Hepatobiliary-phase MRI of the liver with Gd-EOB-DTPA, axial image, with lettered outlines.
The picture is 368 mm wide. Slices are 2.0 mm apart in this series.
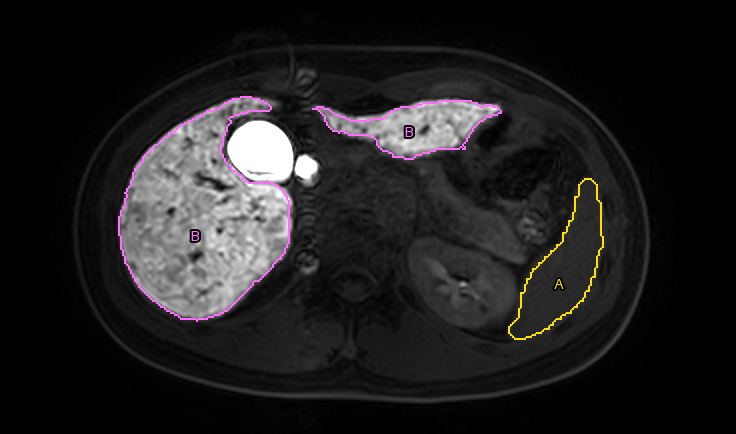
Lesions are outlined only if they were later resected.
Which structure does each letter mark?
A: spleen
B: liver